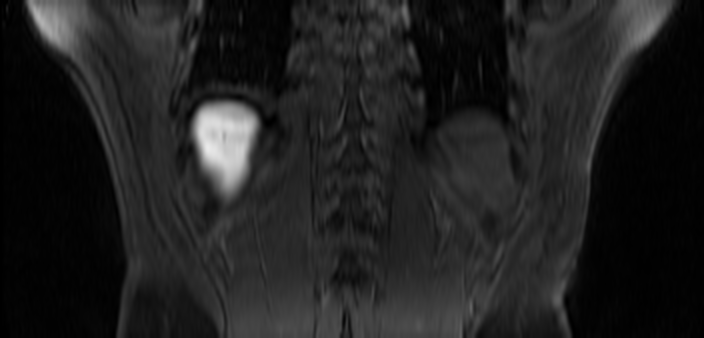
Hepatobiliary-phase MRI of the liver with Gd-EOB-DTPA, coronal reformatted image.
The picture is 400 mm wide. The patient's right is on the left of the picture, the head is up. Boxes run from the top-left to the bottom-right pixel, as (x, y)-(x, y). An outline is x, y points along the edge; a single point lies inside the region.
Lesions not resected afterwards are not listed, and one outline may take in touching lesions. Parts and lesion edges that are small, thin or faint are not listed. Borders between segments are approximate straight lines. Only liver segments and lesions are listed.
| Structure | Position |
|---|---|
| segment 6 | (229, 169) |
| segment 7 | (222, 126) |
No resected lesion lies on this slice.